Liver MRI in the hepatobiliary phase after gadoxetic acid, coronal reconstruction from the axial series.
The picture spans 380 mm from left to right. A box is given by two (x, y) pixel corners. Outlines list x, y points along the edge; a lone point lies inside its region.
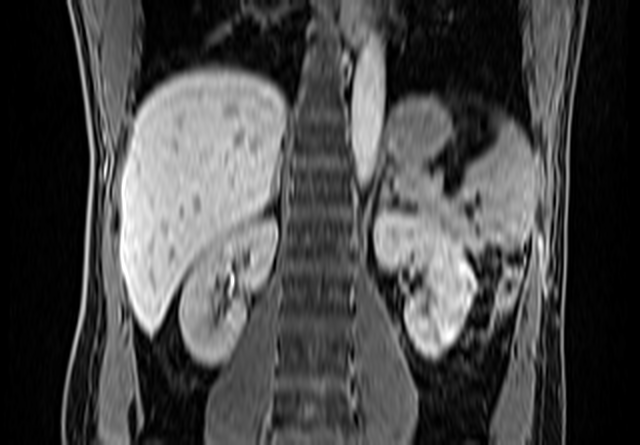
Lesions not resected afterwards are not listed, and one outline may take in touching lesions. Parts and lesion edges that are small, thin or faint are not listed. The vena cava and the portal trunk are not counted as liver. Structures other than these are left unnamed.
The liver is seen at (120, 66)-(283, 333). The spleen occupies (476, 121)-(535, 247).
No lesion that was later resected is cut by this slice.